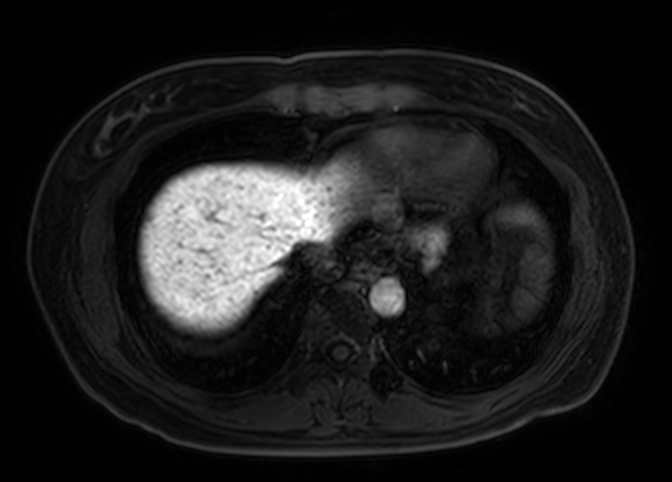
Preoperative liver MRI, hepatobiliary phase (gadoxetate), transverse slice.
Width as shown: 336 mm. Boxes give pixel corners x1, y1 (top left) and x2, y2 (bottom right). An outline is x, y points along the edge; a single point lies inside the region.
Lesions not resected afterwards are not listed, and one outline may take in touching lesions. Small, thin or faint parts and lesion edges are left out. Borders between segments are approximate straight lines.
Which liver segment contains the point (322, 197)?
Couinaud segment II.
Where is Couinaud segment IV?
Outline 206,166 261,166 295,176 305,239 284,249 261,235 162,193 174,180.
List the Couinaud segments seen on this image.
Couinaud segments II, IV, VII and VIII.
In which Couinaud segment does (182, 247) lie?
Couinaud segment VIII.